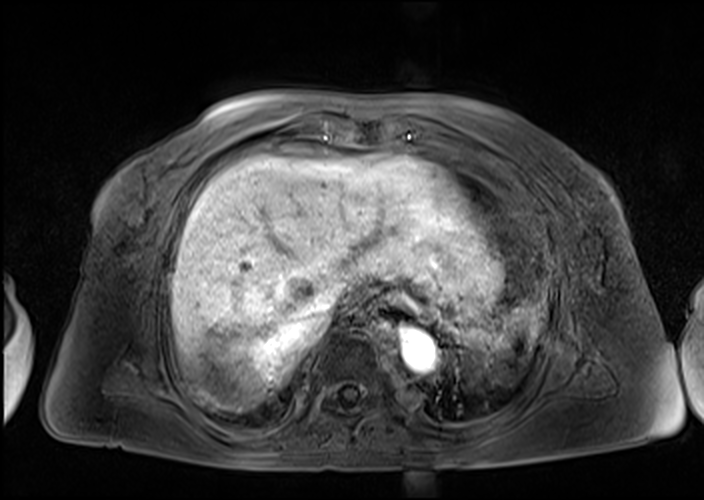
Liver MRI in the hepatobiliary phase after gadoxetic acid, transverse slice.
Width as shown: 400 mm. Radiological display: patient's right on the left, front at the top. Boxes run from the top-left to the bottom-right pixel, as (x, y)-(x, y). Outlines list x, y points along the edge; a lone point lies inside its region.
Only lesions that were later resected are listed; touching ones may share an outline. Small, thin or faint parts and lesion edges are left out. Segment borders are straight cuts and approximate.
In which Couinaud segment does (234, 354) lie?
Segment VII.
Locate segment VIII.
Outline (216, 176) (320, 282) (325, 282) (315, 289) (307, 279) (291, 282) (293, 299) (313, 302) (315, 309) (174, 299) (176, 262) (188, 216) (200, 192).
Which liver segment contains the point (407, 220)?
Segment II.
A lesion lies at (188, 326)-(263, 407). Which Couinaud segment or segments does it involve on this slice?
Segment VII.
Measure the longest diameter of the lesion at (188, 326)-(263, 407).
About 50 mm.
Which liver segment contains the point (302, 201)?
Segment IV.
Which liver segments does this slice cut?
Segments I, II, IV, VII and VIII.